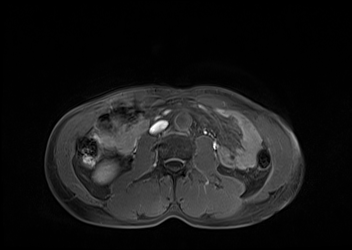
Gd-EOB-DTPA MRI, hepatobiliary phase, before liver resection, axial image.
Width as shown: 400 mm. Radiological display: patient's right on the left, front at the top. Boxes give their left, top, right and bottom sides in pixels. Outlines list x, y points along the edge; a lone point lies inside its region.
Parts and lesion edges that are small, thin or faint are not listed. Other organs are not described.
The right paraspinal muscle group is seen at left=106, top=179, right=169, bottom=217. The left paraspinal muscle group occupies left=176, top=179, right=241, bottom=216.